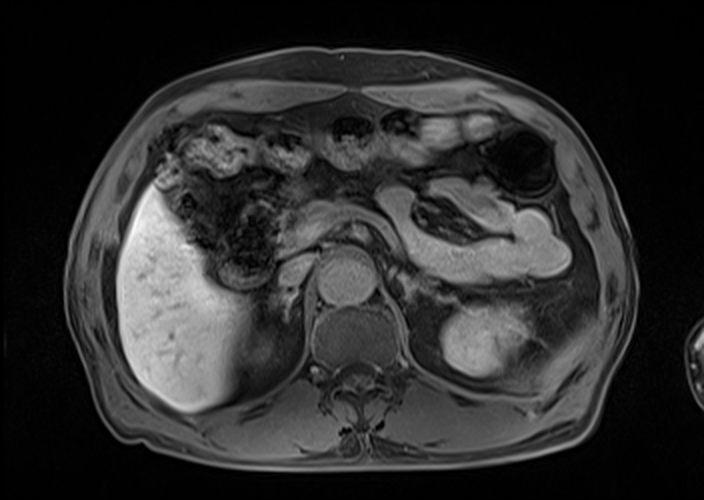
Gd-EOB-DTPA MRI, hepatobiliary phase, before liver resection, axial image.
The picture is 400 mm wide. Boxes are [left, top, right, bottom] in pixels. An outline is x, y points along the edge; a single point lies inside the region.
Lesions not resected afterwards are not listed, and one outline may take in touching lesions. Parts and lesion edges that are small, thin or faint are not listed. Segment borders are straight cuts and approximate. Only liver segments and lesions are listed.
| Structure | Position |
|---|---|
| segment 5 | outline 150,188 159,194 165,211 179,228 185,243 197,252 203,279 231,301 120,327 116,295 118,264 140,200 |
| segment 6 | outline 226,302 233,302 237,308 237,325 227,354 225,393 211,405 191,411 178,409 136,377 124,351 120,328 |